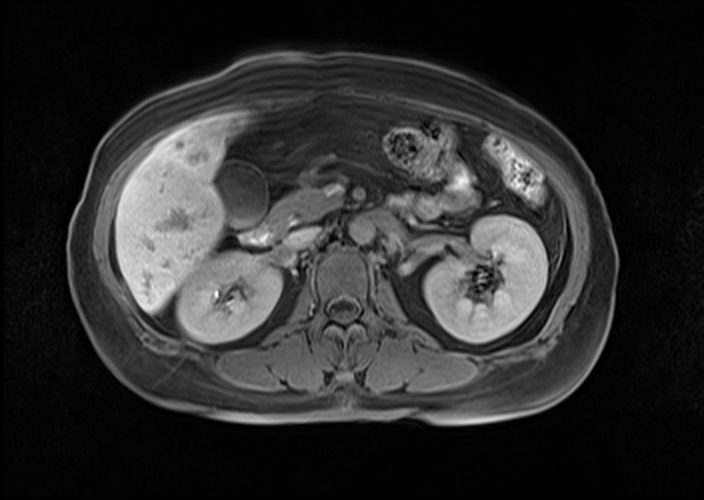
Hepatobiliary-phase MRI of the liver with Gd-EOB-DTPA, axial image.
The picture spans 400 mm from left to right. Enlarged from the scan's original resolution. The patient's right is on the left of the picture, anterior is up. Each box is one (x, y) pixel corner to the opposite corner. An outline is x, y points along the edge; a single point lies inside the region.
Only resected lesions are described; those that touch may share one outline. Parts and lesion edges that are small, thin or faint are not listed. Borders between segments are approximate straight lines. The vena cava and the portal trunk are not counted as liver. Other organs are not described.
The liver occupies (116, 106) to (251, 313). The right paraspinal musculature lies at (216, 336) to (333, 391). The left paraspinal musculature occupies (352, 338) to (473, 393).